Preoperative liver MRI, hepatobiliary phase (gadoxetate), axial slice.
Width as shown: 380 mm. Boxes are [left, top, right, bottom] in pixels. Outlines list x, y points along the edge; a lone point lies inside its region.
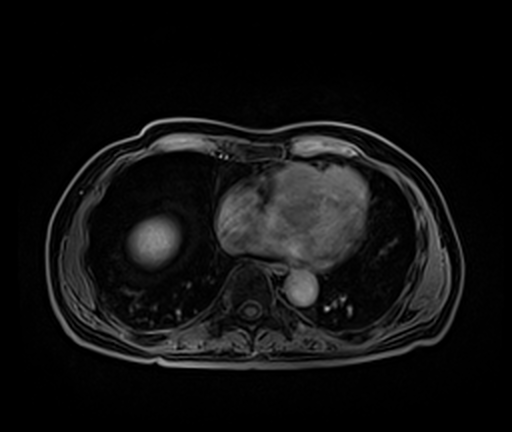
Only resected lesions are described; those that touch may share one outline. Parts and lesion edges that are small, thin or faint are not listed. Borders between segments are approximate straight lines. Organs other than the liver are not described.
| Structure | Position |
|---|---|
| S7 | outline 138,254 169,254 169,255 166,255 161,261 158,261 157,263 148,263 147,261 142,261 141,259 138,259 |
| S8 | outline 154,218 169,220 175,226 175,249 171,253 134,253 130,245 134,230 140,224 |